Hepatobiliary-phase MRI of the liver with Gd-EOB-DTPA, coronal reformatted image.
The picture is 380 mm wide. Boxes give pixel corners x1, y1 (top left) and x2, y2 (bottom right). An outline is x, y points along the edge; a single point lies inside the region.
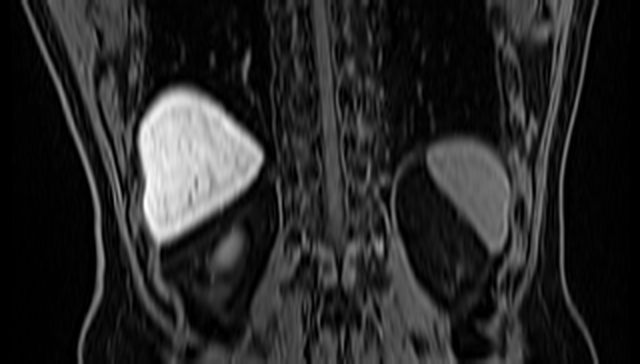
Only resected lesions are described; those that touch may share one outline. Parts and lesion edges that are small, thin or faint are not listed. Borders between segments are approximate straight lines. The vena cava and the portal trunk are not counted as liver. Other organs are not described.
Anatomy and findings:
- Liver: x1=140 y1=91 x2=261 y2=242
- Spleen: x1=426 y1=142 x2=507 y2=252